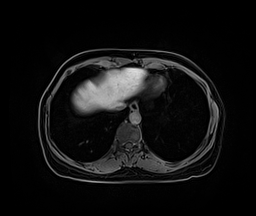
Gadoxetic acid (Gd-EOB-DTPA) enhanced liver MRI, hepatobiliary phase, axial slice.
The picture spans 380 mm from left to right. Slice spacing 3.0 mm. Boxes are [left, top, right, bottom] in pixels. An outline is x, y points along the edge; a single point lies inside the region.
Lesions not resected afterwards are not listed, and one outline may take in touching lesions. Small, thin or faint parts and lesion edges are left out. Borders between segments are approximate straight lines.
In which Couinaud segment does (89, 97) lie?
Couinaud segment VIII.
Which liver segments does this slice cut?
Couinaud segments II, IV and VIII.
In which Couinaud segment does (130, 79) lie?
Couinaud segment II.
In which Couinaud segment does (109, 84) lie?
Couinaud segment IV.